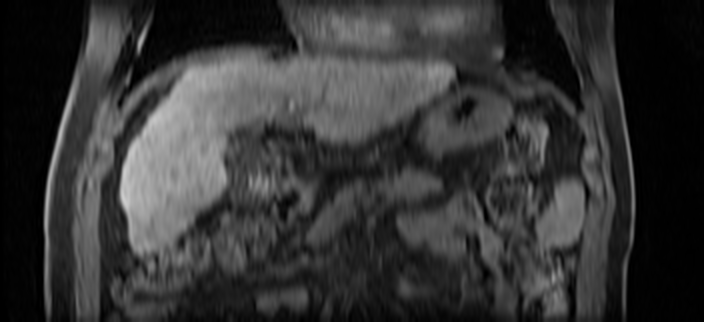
Preoperative liver MRI, hepatobiliary phase (gadoxetate), coronal reformatted image.
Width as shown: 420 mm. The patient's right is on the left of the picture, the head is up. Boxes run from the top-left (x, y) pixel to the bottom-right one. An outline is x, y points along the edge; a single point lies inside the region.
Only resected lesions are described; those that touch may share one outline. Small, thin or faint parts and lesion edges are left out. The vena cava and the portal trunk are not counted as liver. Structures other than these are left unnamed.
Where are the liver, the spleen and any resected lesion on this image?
The liver occupies outline 213,55 410,60 450,65 453,79 408,115 348,140 321,140 300,120 227,130 219,159 229,179 217,199 183,230 153,235 143,251 132,245 120,204 126,152 186,66. The spleen occupies outline 561,181 581,182 583,220 579,222 573,240 569,240 566,246 553,246 542,235 540,222.